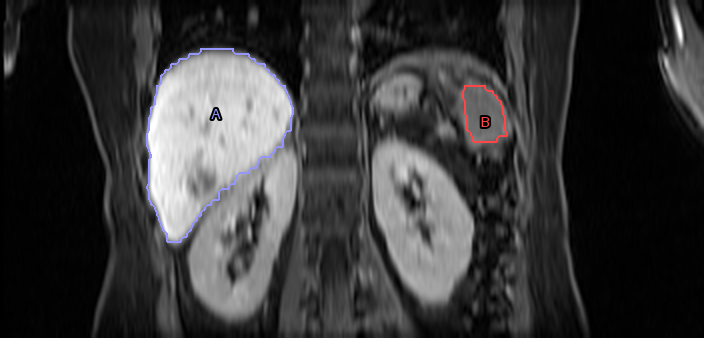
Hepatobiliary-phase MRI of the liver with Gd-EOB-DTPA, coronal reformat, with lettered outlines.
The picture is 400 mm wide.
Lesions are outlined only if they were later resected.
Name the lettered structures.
A: liver
B: spleen